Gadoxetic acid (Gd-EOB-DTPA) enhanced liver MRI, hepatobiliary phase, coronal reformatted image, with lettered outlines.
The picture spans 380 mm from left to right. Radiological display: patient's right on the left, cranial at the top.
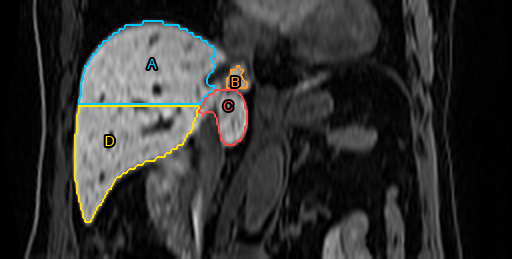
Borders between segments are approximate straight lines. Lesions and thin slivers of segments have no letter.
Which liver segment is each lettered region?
A: Couinaud segment VIII
B: Couinaud segment II
C: Couinaud segment I
D: Couinaud segment V